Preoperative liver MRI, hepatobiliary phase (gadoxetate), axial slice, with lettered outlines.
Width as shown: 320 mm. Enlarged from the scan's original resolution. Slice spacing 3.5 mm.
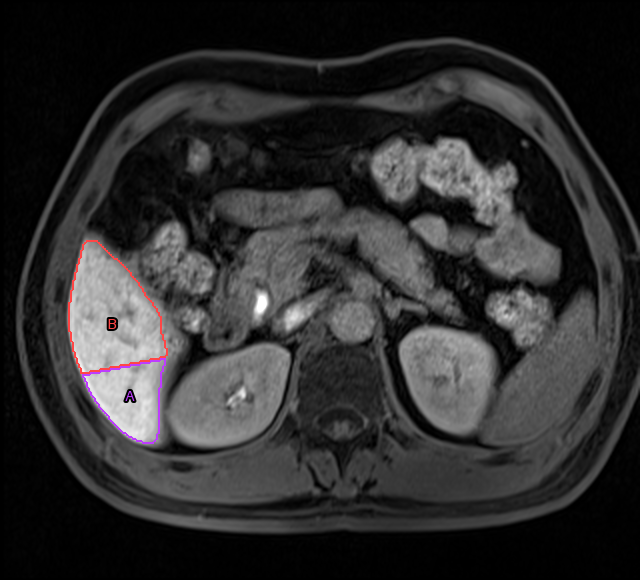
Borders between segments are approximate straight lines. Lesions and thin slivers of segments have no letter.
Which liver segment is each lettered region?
A: segment VI
B: segment V